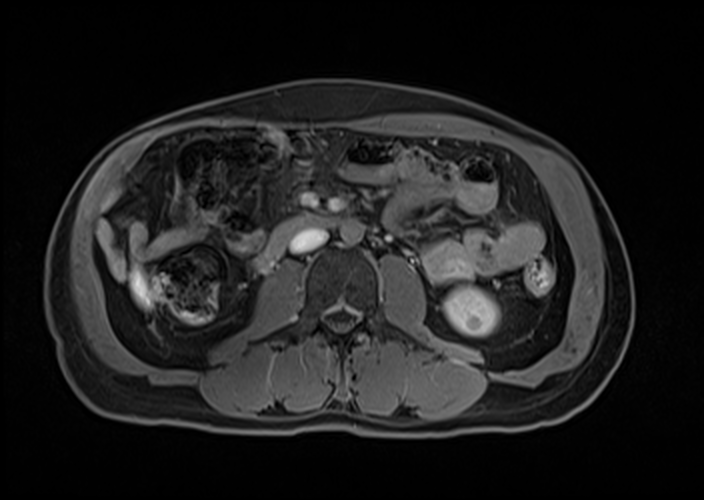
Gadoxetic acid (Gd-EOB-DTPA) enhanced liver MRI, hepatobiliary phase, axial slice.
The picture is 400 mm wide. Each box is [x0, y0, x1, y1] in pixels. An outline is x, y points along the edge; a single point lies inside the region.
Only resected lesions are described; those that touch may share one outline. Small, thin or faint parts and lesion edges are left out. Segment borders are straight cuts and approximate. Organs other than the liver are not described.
S6: outline 134,282 145,282 147,293 153,300 153,309 142,309 140,307 134,297.